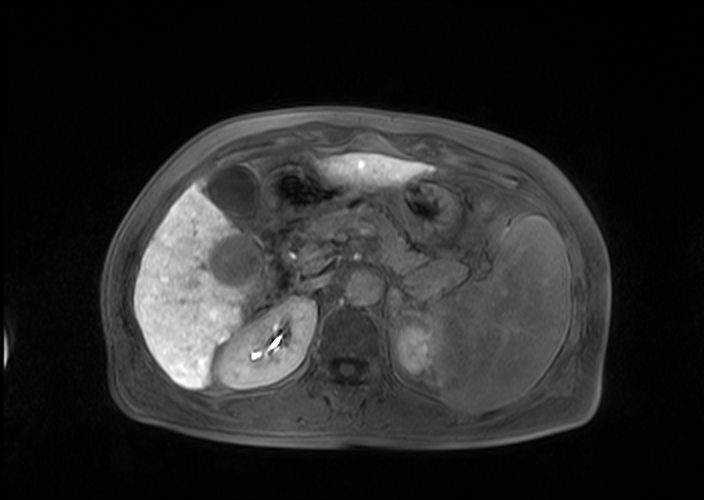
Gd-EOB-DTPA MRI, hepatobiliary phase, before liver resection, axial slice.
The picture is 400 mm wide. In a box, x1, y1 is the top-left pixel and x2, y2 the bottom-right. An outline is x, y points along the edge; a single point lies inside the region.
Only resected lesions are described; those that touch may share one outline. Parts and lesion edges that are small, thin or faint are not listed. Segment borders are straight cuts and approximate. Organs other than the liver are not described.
{"segment III": "x1=318 y1=154 x2=433 y2=189", "segment V": "x1=136 y1=186 x2=265 y2=307", "segment VI": "x1=136 y1=288 x2=249 y2=389", "hepatic lesion": "x1=208 y1=234 x2=265 y2=289; in segment V; longest diameter 34 mm here; darker than the surrounding parenchyma"}